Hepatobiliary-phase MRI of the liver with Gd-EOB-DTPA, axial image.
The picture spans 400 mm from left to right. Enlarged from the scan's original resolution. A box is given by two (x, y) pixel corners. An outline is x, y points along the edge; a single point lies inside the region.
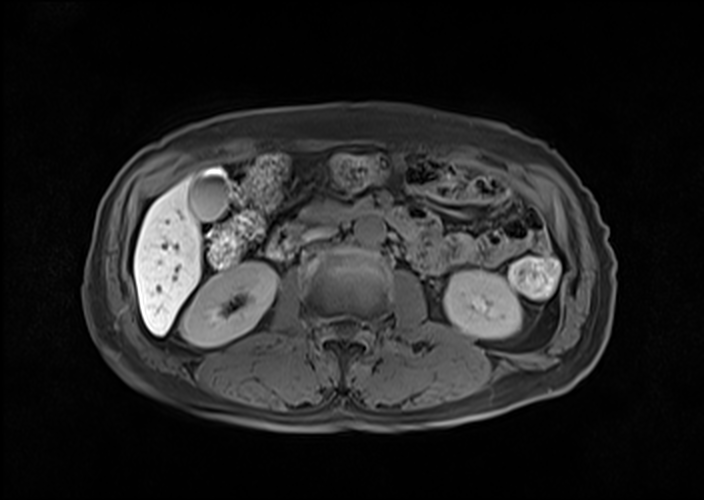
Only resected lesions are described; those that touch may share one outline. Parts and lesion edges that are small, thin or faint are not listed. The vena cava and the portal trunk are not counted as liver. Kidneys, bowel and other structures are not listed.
Findings:
- Liver: outline (188, 176) (191, 181) (187, 186) (187, 213) (199, 230) (201, 277) (175, 312) (167, 333) (156, 335) (150, 331) (140, 311) (134, 279) (134, 252) (150, 206) (162, 194) (183, 184)
- Right paraspinal musculature: outline (298, 348) (307, 352) (308, 364) (318, 356) (333, 364) (333, 385) (329, 391) (320, 391) (319, 401) (313, 405) (280, 409) (234, 401) (198, 381) (198, 368) (218, 358) (265, 356) (274, 350) (293, 352)
- Left paraspinal musculature: outline (442, 344) (477, 346) (485, 364) (485, 377) (475, 393) (445, 405) (400, 407) (392, 403) (368, 407) (362, 394) (348, 385) (348, 370) (354, 362) (369, 358) (377, 364) (378, 356) (384, 350) (417, 358)